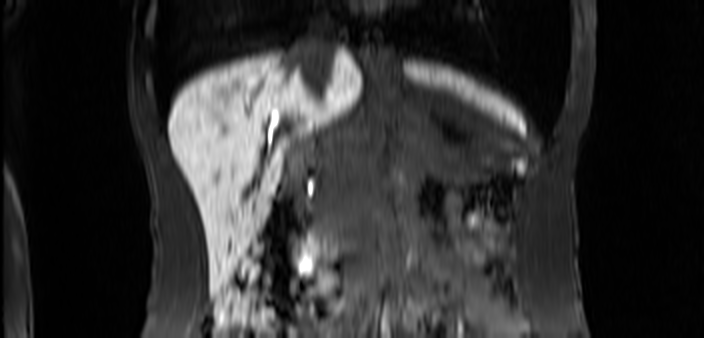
Liver MRI in the hepatobiliary phase after gadoxetic acid, coronal reformat.
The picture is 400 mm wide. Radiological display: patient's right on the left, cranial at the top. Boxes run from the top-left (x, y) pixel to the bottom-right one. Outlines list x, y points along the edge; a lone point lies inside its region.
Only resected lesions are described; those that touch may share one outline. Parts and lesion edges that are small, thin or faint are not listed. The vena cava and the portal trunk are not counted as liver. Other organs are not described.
The liver lies at outline 338,48 351,54 363,75 353,109 337,120 313,120 296,136 292,133 302,115 273,122 275,141 285,143 275,204 213,295 202,212 170,141 170,112 182,85 215,63 251,53 284,53 283,61 299,70 311,98 322,100 and outline 407,58 448,63 451,69 458,69 461,74 478,79 481,85 489,85 491,90 506,95 525,117 525,135 513,131 496,115 477,110 468,99 459,99 448,89 437,89 434,83 414,83 404,72.